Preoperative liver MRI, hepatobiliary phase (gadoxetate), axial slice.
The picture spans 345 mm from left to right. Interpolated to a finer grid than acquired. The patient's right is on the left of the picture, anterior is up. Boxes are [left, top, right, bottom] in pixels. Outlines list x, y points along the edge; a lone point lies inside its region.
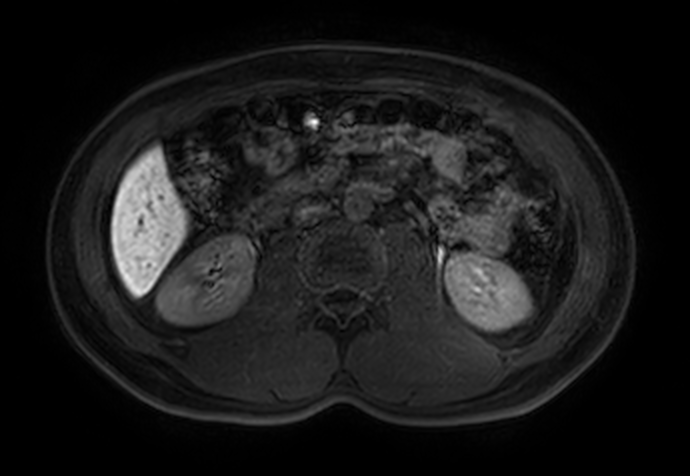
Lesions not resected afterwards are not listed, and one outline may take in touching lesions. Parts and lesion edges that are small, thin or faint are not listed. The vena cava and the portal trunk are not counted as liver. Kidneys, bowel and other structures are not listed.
The liver is seen at [112, 150, 183, 295]. The right paraspinal musculature lies at [186, 324, 333, 399]. The left paraspinal musculature occupies [348, 326, 501, 407].